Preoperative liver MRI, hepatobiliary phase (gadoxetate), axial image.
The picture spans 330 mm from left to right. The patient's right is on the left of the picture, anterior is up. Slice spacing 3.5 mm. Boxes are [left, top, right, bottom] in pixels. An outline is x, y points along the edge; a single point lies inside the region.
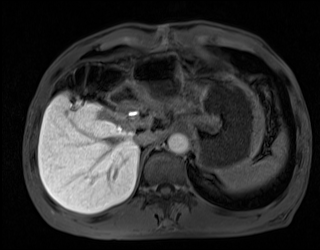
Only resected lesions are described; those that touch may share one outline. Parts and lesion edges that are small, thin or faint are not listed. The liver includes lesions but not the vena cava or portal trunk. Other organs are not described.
The liver occupies [37, 89, 139, 214]. The spleen lies at outline 283,129 286,138 284,161 280,168 266,181 251,189 235,190 227,187 215,174 217,170 225,173 239,173 247,171 261,159 274,156 275,153 273,152 272,147.
No lesion that was later resected is cut by this slice.